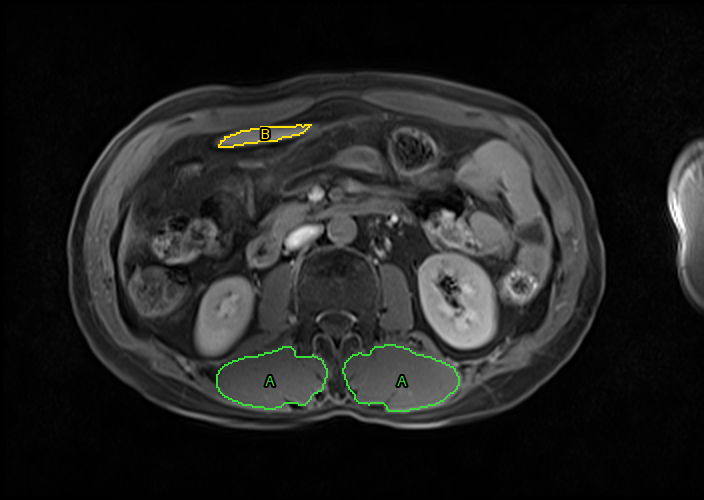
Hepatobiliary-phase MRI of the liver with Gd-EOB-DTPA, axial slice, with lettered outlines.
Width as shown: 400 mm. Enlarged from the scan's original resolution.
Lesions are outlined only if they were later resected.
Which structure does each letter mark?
A: paraspinal musculature
B: liver